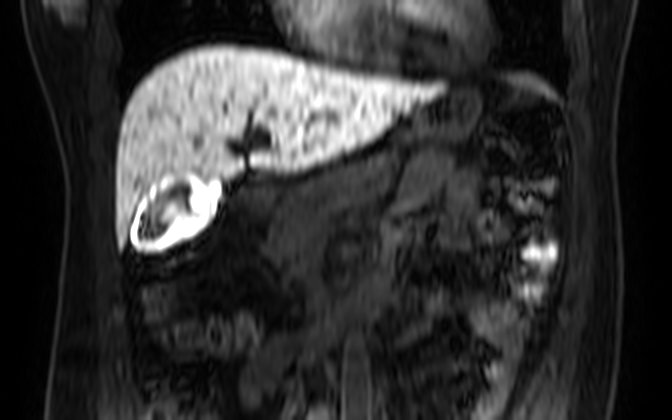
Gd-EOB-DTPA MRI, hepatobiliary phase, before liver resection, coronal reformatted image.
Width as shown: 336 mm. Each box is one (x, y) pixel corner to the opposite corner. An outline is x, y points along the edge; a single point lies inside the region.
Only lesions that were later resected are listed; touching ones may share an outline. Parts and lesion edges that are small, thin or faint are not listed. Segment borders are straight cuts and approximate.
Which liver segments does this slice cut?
S2, S3, S4, S5 and S8.
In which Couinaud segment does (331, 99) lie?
S2.
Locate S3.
Outline 274,132 383,134 360,147 341,151 336,159 325,159 322,163 313,163 298,171 249,167 252,162 248,158 250,153 270,148.
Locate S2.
Outline 300,64 322,64 325,68 366,72 369,76 398,76 401,80 442,80 445,90 424,107 395,119 388,131 282,131 300,98.